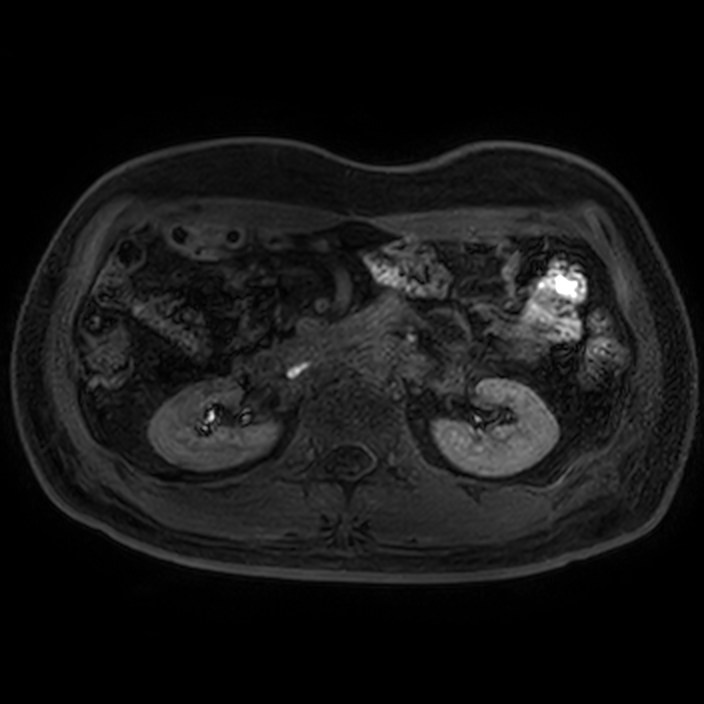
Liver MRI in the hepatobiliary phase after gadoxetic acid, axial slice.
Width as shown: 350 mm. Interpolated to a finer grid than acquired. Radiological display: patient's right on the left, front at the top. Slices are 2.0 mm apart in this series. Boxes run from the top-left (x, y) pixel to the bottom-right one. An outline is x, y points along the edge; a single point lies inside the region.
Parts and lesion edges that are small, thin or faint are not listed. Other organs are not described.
Right back muscle group (paraspinal): outline 262,482 301,482 306,496 314,482 335,486 345,492 343,517 334,523 322,515 321,537 295,531 283,537 252,537 182,525 162,517 148,503 148,496 200,490 233,498. Left back muscle group (paraspinal): outline 416,484 459,488 478,506 482,503 482,490 519,490 543,499 533,519 521,531 495,543 418,545 411,539 386,543 372,535 371,523 354,521 352,498 358,488 401,486 411,492.